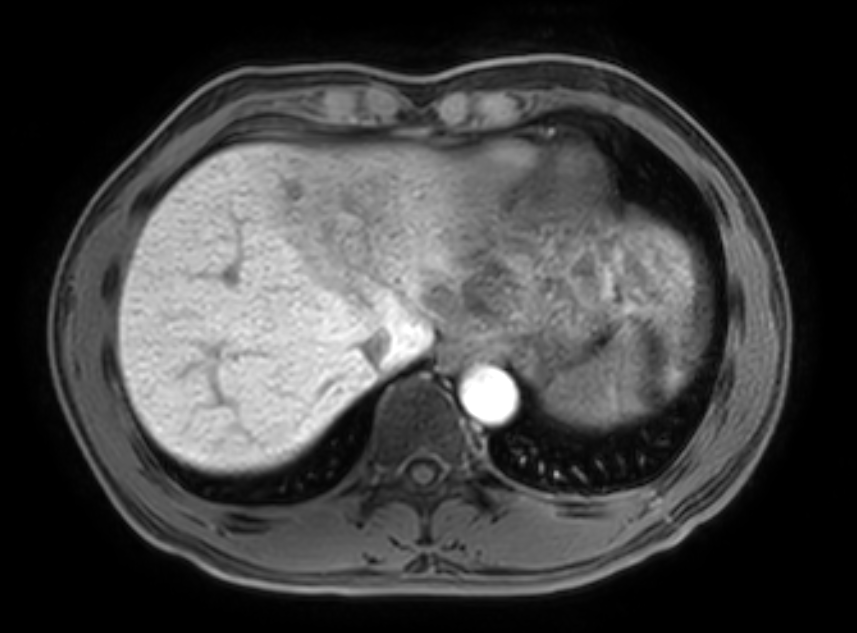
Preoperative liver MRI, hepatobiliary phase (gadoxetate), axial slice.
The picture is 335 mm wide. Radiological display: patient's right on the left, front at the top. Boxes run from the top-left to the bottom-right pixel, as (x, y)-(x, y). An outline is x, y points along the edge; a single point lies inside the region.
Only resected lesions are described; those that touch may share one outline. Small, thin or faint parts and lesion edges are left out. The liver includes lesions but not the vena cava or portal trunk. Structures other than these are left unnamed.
{"liver": "outline (266, 145) (360, 150) (391, 160) (403, 149) (431, 147) (470, 165) (491, 186) (498, 244) (523, 277) (524, 291) (492, 341) (451, 343) (429, 321) (429, 344) (396, 367) (385, 365) (393, 341) (377, 325) (361, 347) (373, 382) (314, 446) (277, 469) (222, 475) (172, 458) (141, 425) (120, 370) (119, 296) (136, 242) (164, 196) (208, 158) and outline (633, 207) (646, 210) (654, 220) (673, 228) (691, 248) (700, 267) (696, 372) (688, 385) (668, 396) (663, 386) (663, 348) (651, 316) (645, 311) (641, 259) (632, 243) (627, 209)", "spleen": "outline (632, 325) (644, 338) (644, 358) (627, 400) (608, 415) (564, 407) (549, 389) (553, 381) (588, 365)", "hepatic lesion": "outline (463, 240) (499, 248) (524, 280) (517, 309) (489, 331) (456, 325) (423, 300) (424, 280) (434, 258); 41 mm across on this slice; darker than the surrounding parenchyma"}